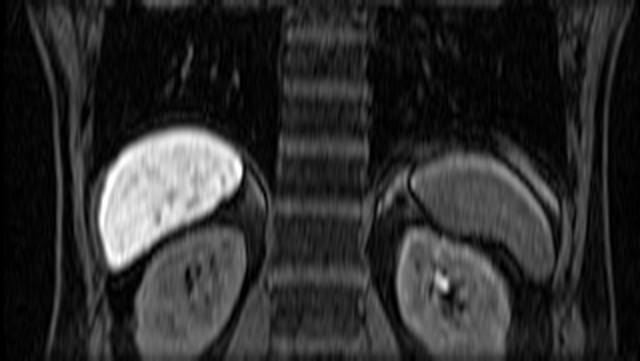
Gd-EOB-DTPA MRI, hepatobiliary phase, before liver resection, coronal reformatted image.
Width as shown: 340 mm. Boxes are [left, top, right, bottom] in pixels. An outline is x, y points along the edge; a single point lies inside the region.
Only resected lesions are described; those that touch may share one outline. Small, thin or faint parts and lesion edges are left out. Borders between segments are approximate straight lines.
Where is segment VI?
Outline 117,158 241,158 243,179 237,181 239,190 223,196 219,207 204,219 193,219 190,225 173,230 113,275 100,241 98,210 108,179 106,170.
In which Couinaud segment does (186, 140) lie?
Segment VII.
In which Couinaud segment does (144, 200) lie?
Segment VI.
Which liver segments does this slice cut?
Segments VI and VII.
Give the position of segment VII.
Outline 175,124 198,124 201,130 214,130 232,141 241,157 118,157 123,147 138,141 141,135 150,135 153,130 172,130.